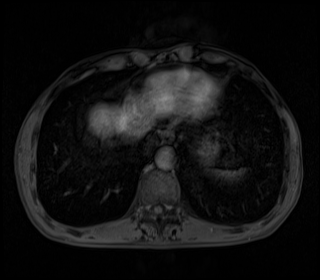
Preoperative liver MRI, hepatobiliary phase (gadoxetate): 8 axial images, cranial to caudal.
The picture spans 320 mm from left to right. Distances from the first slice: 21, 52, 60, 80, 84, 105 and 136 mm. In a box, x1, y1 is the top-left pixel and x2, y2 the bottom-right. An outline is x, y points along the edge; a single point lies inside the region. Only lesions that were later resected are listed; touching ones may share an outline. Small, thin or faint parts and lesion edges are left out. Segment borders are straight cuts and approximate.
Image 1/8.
Shows Couinaud segment VIII.
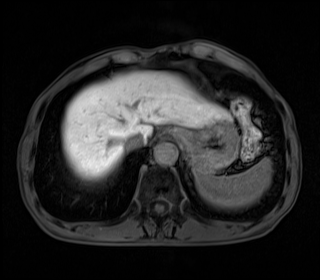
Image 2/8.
Shows Couinaud segments I, II, IV, VII and VIII.
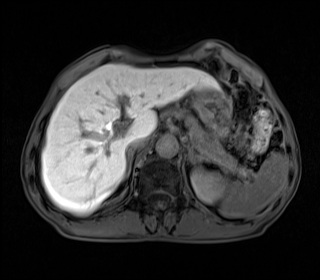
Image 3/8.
Shows Couinaud segments I, III, IV, V and VI.
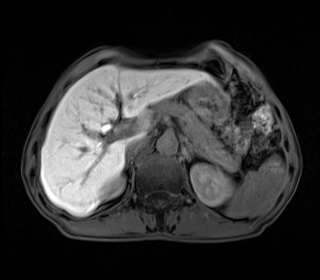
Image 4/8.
Shows Couinaud segments I, III, IV, V and VI.
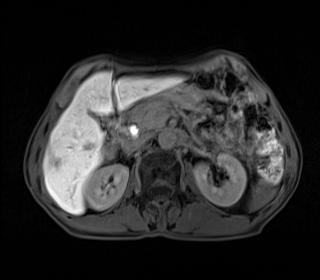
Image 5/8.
Shows Couinaud segments III, IV, V and VI. Liver lesion at x1=46 y1=144 x2=62 y2=171, located in Couinaud segment VI, measuring 29 mm on this slice, hypointense relative to the liver.
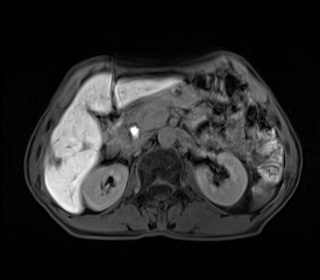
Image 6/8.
Shows Couinaud segments III, IV, V and VI. Liver lesion at x1=44 y1=145 x2=61 y2=170, in Couinaud segment VI, 27 mm across on this slice, darker than the surrounding parenchyma.
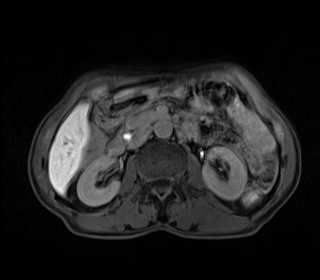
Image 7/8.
Shows Couinaud segments III, V and VI.
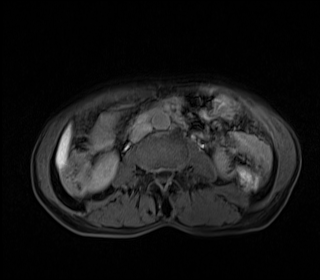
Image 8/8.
Shows the liver.
Overall: liver lesion in Couinaud segment VI, up to 29 mm across; later resected. Histology of the resected specimen: hepatocellular carcinoma. Non-tumoral liver on pathology: fibrosis or cirrhosis.